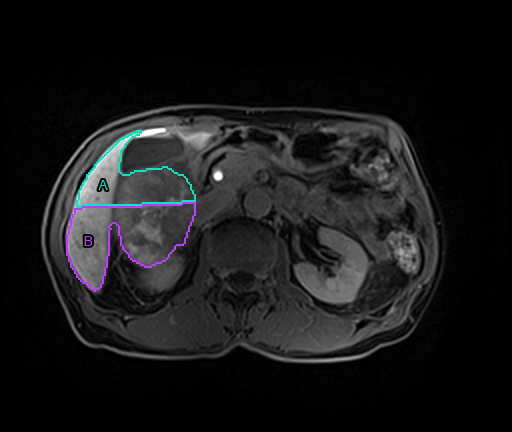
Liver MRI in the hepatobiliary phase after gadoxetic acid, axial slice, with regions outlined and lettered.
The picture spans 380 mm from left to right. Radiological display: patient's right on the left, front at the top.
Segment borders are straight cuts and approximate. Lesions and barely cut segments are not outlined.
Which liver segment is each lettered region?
A: segment V
B: segment VI